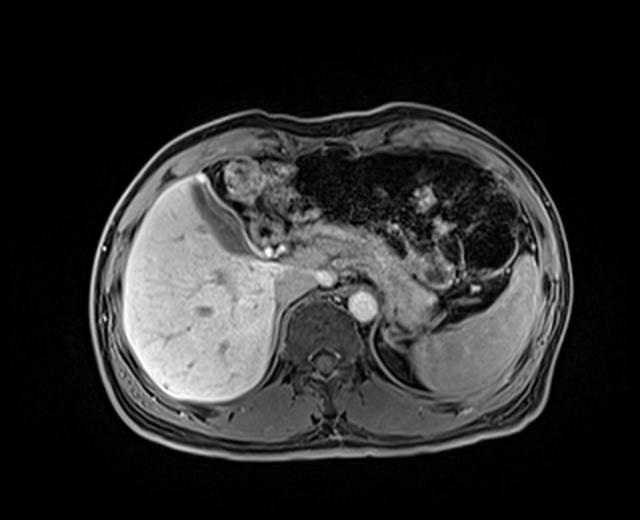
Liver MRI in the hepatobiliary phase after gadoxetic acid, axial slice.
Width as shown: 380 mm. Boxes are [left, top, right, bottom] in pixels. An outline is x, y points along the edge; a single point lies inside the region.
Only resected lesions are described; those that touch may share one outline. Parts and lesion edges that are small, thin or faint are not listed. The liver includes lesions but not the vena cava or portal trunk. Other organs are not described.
The liver lies at box [122, 180, 281, 401] and point (326, 277). The spleen lies at outline 522,256 531,256 535,262 537,311 509,361 489,381 469,391 446,393 428,385 412,365 416,342 461,330 466,322 493,310 510,289 516,260.
No lesion that was later resected is cut by this slice.